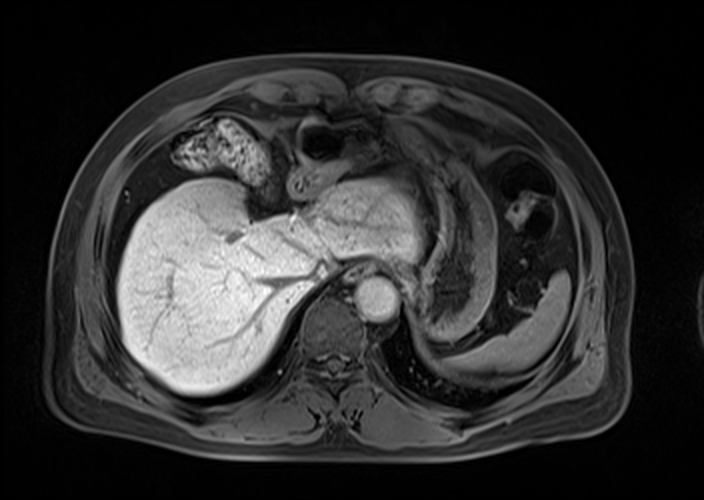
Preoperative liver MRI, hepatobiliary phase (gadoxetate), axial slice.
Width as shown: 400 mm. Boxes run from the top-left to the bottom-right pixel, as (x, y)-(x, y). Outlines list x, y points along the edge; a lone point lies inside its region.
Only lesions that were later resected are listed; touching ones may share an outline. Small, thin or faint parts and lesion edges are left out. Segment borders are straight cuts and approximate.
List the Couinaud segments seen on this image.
S3, S4, S7 and S8.
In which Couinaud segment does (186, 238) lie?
S8.
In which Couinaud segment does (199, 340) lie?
S7.
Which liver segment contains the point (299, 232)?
S4.
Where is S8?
Outline (182, 182) (191, 182) (234, 212) (247, 216) (290, 248) (315, 260) (315, 269) (299, 279) (118, 289) (122, 252) (136, 220) (154, 200).
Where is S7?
Outline (270, 280) (315, 280) (315, 287) (287, 312) (267, 359) (233, 387) (211, 395) (184, 395) (168, 387) (134, 359) (124, 345) (118, 290).